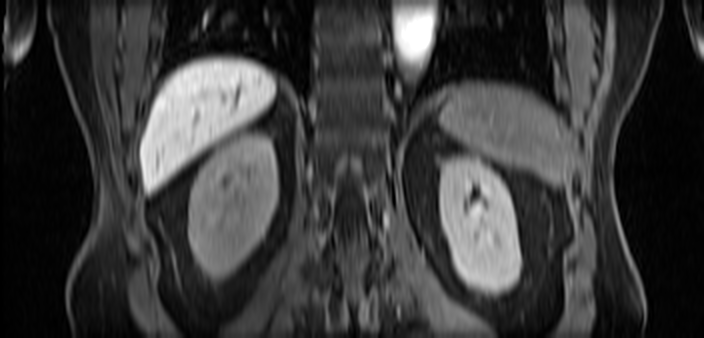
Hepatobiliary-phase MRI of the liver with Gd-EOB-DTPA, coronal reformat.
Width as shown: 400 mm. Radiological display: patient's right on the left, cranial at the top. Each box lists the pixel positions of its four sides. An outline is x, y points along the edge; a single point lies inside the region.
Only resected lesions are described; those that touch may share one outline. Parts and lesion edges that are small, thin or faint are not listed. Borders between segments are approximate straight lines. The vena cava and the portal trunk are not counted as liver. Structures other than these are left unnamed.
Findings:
- Liver: outline (195, 58) (246, 58) (249, 63) (256, 63) (259, 69) (266, 69) (275, 80) (271, 104) (266, 110) (257, 110) (253, 120) (247, 120) (238, 131) (227, 131) (197, 157) (191, 157) (188, 163) (181, 165) (178, 173) (164, 179) (151, 194) (142, 194) (144, 180) (138, 149) (148, 125) (152, 101) (170, 75) (177, 69) (184, 69)
- Spleen: outline (462, 85) (501, 85) (503, 90) (516, 90) (534, 100) (557, 128) (561, 172) (545, 179) (524, 163) (486, 157) (451, 136) (440, 125) (440, 112) (450, 91) (460, 90)
No lesion that was later resected is cut by this slice.